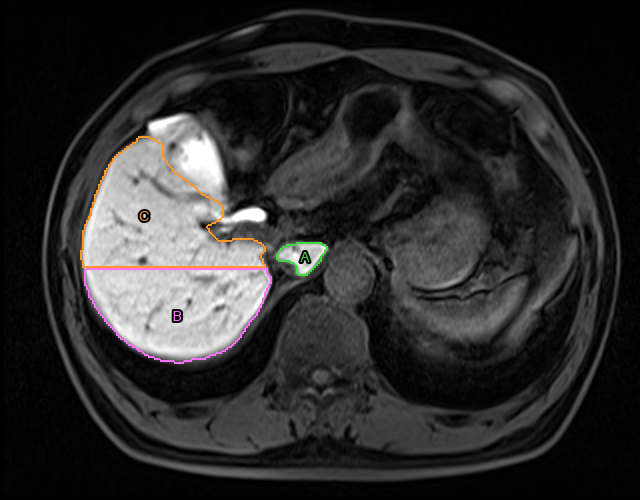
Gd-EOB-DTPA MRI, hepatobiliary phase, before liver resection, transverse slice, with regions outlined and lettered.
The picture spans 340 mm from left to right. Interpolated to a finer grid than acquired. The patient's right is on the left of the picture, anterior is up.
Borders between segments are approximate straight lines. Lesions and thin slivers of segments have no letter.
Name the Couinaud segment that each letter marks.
A: segment I
B: segment VII
C: segment VIII